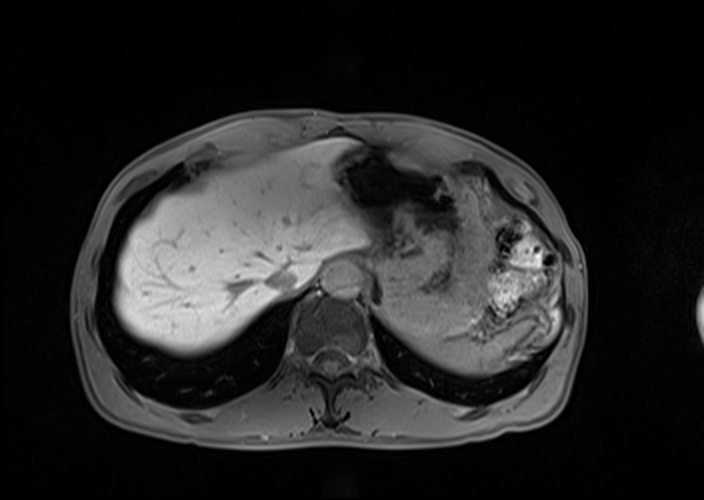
Hepatobiliary-phase MRI of the liver with Gd-EOB-DTPA, axial image.
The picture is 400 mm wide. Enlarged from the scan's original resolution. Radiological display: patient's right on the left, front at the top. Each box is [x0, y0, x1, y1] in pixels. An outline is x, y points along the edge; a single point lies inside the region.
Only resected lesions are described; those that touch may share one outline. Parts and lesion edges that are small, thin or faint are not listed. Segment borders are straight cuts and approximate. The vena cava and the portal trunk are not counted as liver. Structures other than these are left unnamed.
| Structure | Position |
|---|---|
| liver | [118, 138, 365, 351] |
| spleen | outline 518,324 525,326 525,333 513,345 504,347 501,355 490,357 487,363 470,367 469,371 467,367 448,365 432,353 432,346 443,346 444,342 456,340 485,346 496,334 509,332 |
No resected lesion lies on this slice.